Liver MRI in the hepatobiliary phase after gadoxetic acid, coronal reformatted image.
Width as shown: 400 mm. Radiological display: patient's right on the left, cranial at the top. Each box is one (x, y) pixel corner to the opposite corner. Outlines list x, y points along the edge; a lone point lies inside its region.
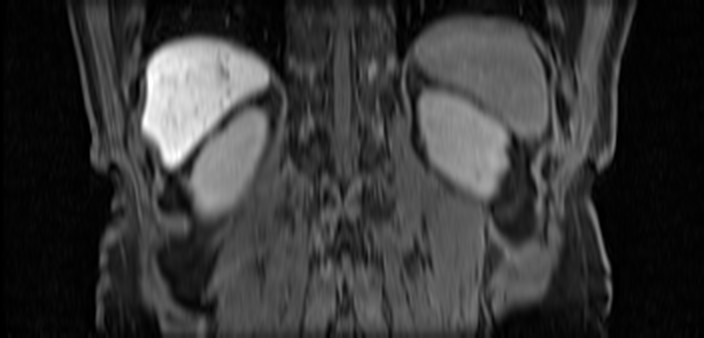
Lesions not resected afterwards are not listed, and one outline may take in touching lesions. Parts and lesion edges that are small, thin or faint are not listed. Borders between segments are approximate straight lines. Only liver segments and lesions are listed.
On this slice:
- Segment VI: (175, 139)
- Segment VII: (195, 80)